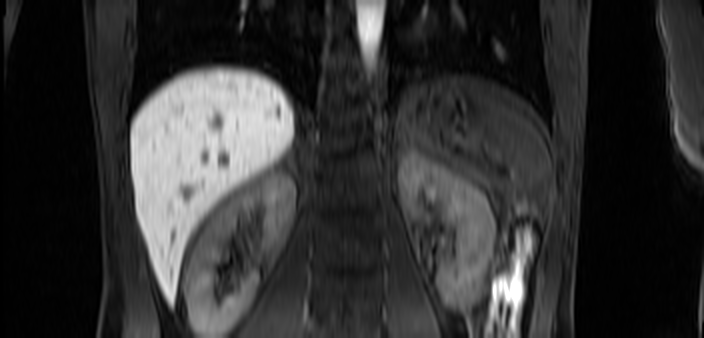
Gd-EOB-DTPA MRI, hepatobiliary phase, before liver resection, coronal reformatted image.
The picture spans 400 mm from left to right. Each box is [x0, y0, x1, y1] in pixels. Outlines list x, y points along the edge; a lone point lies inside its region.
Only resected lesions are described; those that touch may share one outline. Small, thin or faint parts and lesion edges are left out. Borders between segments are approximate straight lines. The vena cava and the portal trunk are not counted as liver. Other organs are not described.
The liver occupies [128, 63, 295, 305]. The spleen is seen at outline 475,90 506,95 513,109 522,111 531,122 545,149 546,179 521,184 519,179 506,178 514,172 506,154 490,131 476,130 482,117 470,114 476,109 470,98.
No resected lesion lies on this slice.